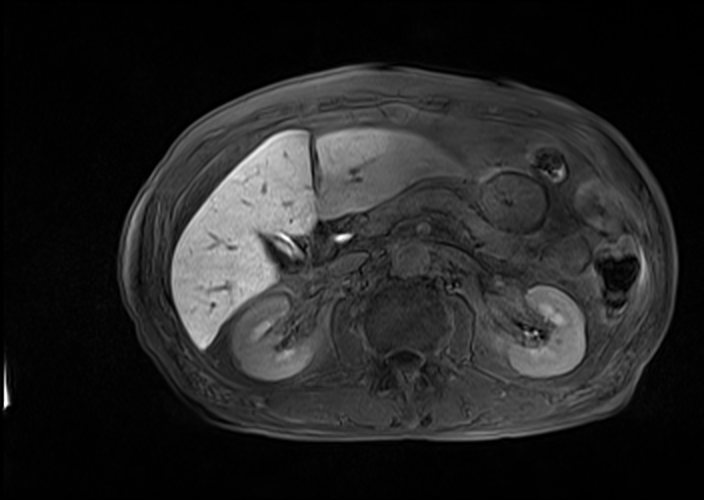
Hepatobiliary-phase MRI of the liver with Gd-EOB-DTPA, axial image.
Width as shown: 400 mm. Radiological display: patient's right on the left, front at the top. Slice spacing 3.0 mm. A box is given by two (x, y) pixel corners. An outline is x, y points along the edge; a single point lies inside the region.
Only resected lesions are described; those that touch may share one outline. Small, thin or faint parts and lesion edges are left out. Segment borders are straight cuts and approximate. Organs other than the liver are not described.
Segment 3: outline (352, 128) (395, 128) (425, 136) (447, 150) (463, 171) (459, 177) (424, 177) (395, 197) (367, 209) (346, 211) (339, 217) (324, 215) (324, 174) (316, 144) (328, 132). Segment 4: outline (286, 130) (307, 130) (321, 217) (305, 233) (240, 167) (258, 146). Segment 5: outline (238, 168) (301, 233) (270, 237) (265, 242) (275, 269) (172, 267) (176, 244) (186, 224). Segment 6 lies at outline (172, 268) (275, 270) (277, 281) (248, 297) (245, 303) (226, 315) (213, 339) (198, 349) (186, 335) (174, 309).
No resected lesion lies on this slice.